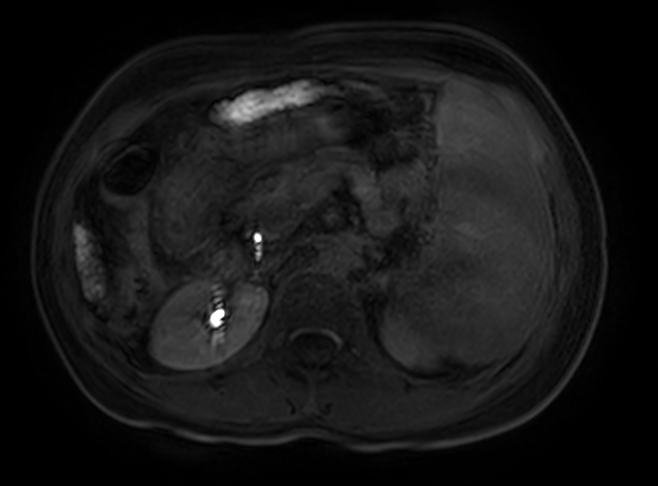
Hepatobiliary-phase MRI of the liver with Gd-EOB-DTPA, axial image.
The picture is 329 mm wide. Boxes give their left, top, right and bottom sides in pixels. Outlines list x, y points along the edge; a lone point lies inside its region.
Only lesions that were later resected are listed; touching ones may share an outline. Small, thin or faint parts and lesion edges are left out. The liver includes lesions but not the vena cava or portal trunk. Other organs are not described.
{"liver": "outline (76, 226) (91, 234) (97, 246) (103, 270) (103, 283) (95, 292) (93, 299) (84, 291) (76, 267) (76, 254) (78, 253) (74, 243) and outline (302, 80) (307, 80) (314, 88) (323, 86) (325, 95) (285, 111) (264, 115) (247, 125) (214, 127) (210, 119) (212, 112) (230, 98) (245, 96) (250, 90) (271, 92) (282, 84)", "spleen": "outline (452, 82) (485, 96) (509, 118) (537, 158) (553, 202) (555, 269) (545, 309) (521, 349) (483, 365) (466, 365) (420, 337) (396, 303) (396, 294) (430, 261) (440, 241) (434, 194) (442, 152) (432, 116) (442, 88)"}